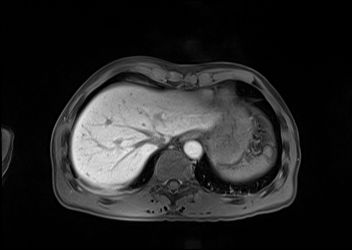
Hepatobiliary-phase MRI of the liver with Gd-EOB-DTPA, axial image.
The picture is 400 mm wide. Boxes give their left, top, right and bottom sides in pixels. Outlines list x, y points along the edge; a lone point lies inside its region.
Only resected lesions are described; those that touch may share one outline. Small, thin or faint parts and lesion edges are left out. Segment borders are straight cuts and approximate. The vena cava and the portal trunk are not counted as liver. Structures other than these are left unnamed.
{"liver": "outline (122, 84) (146, 88) (158, 93) (171, 91) (182, 93) (212, 113) (215, 121) (208, 128) (193, 127) (173, 136) (168, 141) (165, 140) (161, 133) (151, 134) (147, 142) (155, 145) (155, 148) (132, 179) (112, 187) (91, 184) (83, 179) (74, 167) (71, 151) (72, 135) (88, 104) (106, 89)", "spleen": "outline (267, 146) (271, 148) (271, 154) (265, 157) (267, 166) (262, 171) (248, 175) (244, 178) (230, 178) (222, 173) (222, 171) (225, 169) (228, 170) (229, 168) (240, 163) (247, 163) (250, 160) (261, 156) (263, 150)"}
No lesion that was later resected is cut by this slice.